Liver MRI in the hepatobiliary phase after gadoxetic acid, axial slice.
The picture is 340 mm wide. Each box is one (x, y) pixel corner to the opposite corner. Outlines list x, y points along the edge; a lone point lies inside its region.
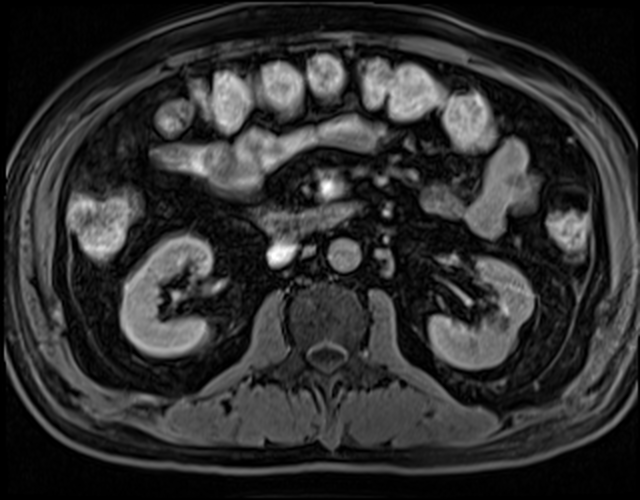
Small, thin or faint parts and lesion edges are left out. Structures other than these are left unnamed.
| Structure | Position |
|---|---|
| right paraspinal musculature | outline 256,384 273,384 284,394 307,390 321,414 313,433 293,443 266,439 261,445 242,445 235,441 196,441 174,435 164,427 164,418 174,406 221,398 227,410 230,396 242,386 |
| left paraspinal musculature | outline 390,382 409,386 432,400 487,410 495,414 497,425 481,437 463,441 422,439 394,443 384,437 364,445 338,423 340,400 350,390 367,392 |